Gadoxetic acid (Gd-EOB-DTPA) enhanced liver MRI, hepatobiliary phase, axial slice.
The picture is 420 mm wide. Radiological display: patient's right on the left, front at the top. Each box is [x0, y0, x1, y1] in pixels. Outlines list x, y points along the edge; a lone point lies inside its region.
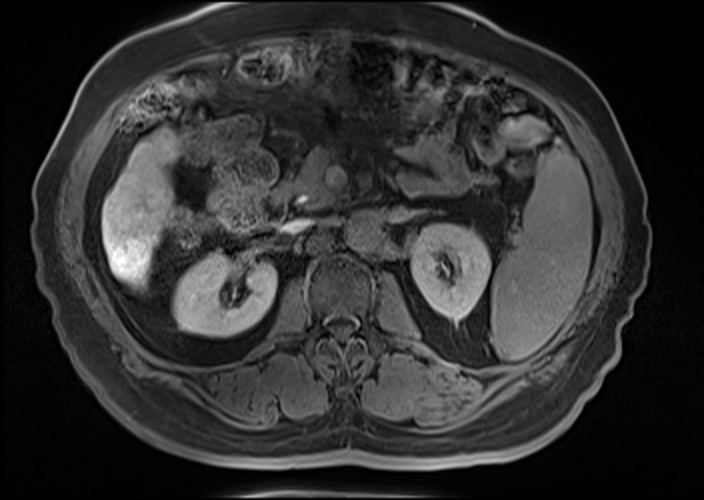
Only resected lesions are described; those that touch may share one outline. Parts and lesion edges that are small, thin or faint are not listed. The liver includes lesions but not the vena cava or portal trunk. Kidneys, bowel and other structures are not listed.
{"liver": "[102, 144, 171, 283]", "spleen": "[494, 150, 589, 355]", "right paraspinal musculature": "[210, 354, 335, 423]", "left paraspinal musculature": "[354, 354, 481, 423]"}
No lesion that was later resected is cut by this slice.